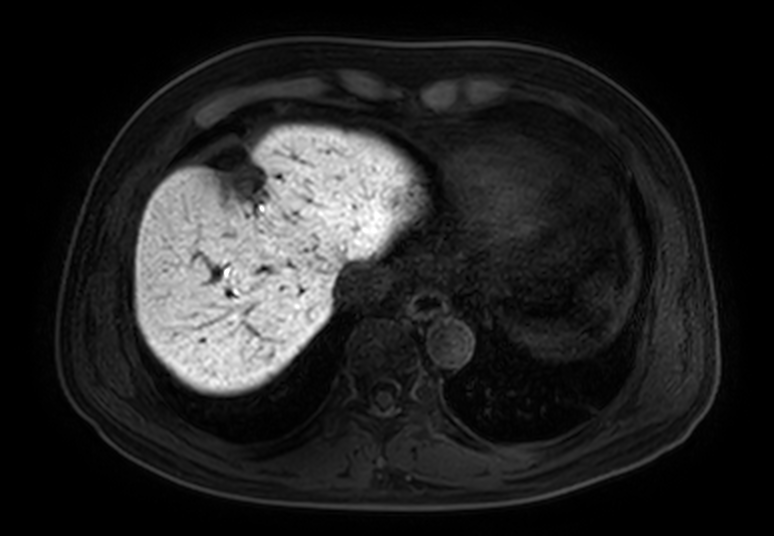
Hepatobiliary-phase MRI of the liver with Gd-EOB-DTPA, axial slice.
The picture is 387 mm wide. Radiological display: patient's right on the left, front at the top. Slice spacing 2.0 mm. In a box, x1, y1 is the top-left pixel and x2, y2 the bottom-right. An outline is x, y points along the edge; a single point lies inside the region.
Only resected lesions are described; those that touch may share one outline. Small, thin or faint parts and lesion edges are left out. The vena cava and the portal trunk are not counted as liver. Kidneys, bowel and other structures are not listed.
The liver is seen at outline 280,124 375,132 380,142 419,166 427,196 423,221 389,251 350,261 339,270 329,317 267,381 241,391 206,391 165,363 160,365 148,351 136,305 138,232 150,198 178,168 205,162 222,172 243,172 254,163 250,142. The focal liver lesion occupies outline 406,184 421,184 425,190 427,201 423,211 413,217 388,213 382,203 384,194 388,190, measuring 23 mm on this slice, darker than the surrounding parenchyma.